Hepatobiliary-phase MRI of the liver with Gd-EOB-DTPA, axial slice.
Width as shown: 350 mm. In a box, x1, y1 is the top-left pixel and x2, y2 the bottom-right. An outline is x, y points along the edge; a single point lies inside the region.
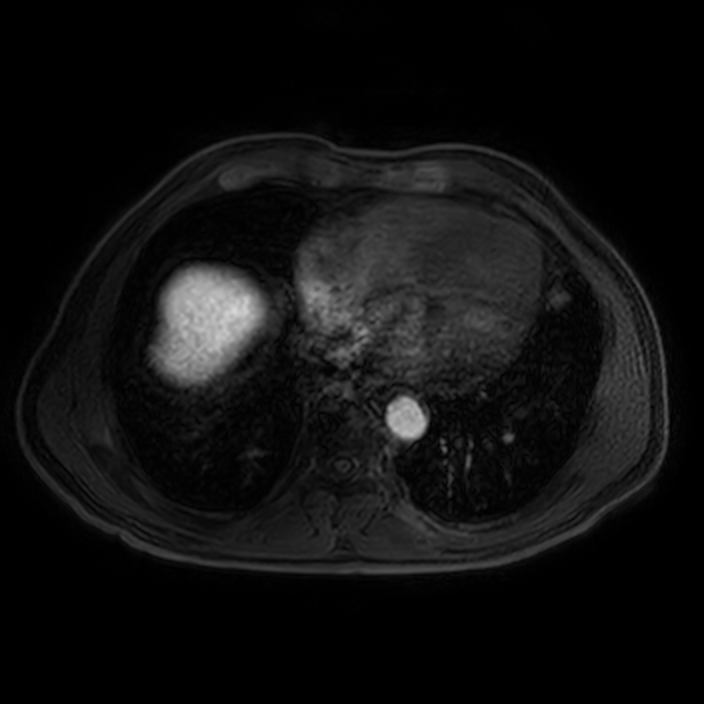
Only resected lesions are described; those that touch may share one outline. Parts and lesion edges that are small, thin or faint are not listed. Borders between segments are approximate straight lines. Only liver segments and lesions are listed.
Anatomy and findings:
- S4: outline 198,268 231,272 245,280 259,296 261,313 244,307 212,287 192,271
- S8: outline 186,272 193,272 224,296 259,314 259,325 227,363 168,373 154,357 154,346 162,329 162,298 170,284